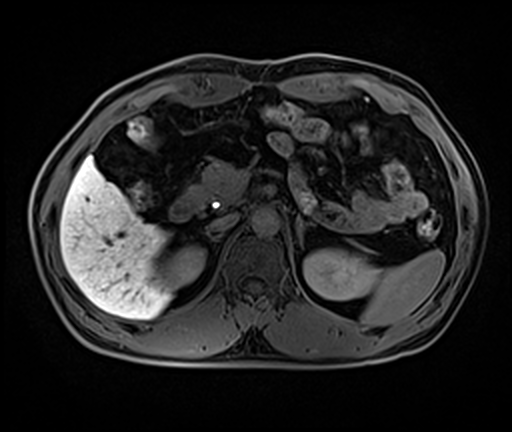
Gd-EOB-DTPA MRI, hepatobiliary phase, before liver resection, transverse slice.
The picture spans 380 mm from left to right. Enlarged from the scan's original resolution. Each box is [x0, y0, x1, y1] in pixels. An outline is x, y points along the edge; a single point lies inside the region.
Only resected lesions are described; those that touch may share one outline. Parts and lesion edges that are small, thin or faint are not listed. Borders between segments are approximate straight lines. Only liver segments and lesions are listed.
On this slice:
- Segment V (right anterior section, inferior): outline 86,158 93,160 93,165 101,177 119,190 131,211 144,224 155,226 163,234 163,241 159,247 67,265 64,263 60,245 62,208 68,190
- Segment VI (right posterior section, inferior): outline 150,248 159,248 151,258 153,281 162,292 169,294 169,299 153,317 147,319 124,317 98,307 78,287 66,267 68,264
This slice passes through no resected lesion.